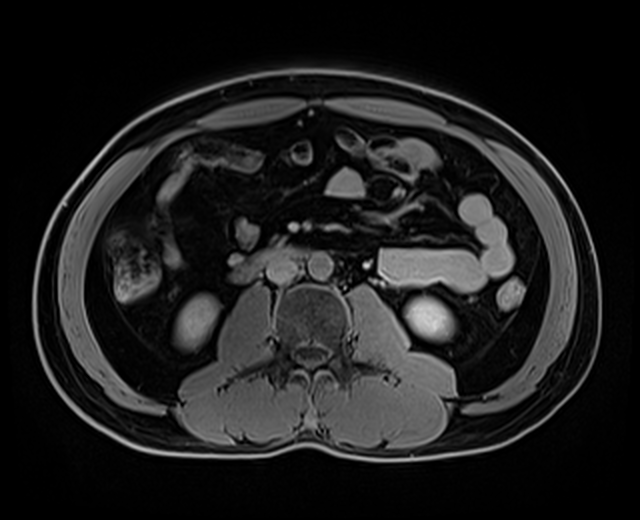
Hepatobiliary-phase MRI of the liver with Gd-EOB-DTPA, axial slice.
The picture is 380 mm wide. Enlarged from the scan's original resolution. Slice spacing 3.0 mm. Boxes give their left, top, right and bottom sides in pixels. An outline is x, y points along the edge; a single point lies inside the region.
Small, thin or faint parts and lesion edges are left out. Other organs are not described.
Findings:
- Right back muscle group (paraspinal): left=184, top=380, right=305, bottom=443
- Left back muscle group (paraspinal): left=318, top=378, right=445, bottom=445